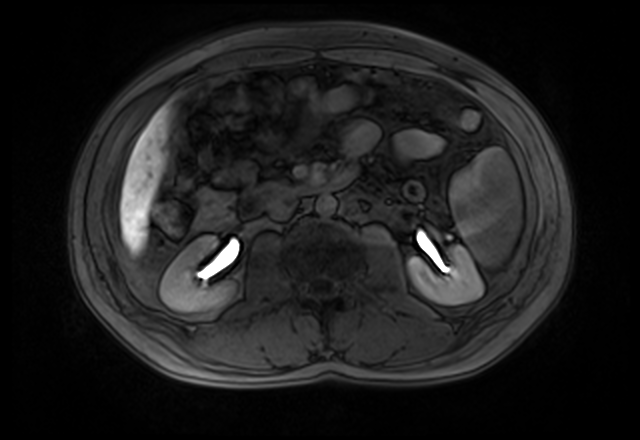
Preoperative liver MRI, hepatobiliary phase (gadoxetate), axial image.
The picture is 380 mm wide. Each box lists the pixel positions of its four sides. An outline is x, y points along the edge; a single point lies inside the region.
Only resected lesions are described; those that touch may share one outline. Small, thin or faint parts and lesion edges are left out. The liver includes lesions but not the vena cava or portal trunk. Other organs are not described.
The liver occupies left=120, top=108, right=165, bottom=251. Spleen: left=450, top=148, right=521, bottom=269. The right paraspinal muscle group (erector spinae) lies at left=194, top=312, right=323, bottom=369. Left paraspinal muscle group (erector spinae): left=332, top=306, right=457, bottom=365.